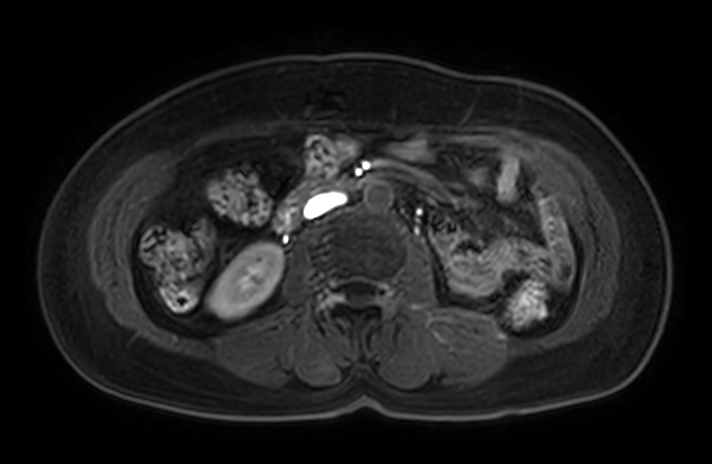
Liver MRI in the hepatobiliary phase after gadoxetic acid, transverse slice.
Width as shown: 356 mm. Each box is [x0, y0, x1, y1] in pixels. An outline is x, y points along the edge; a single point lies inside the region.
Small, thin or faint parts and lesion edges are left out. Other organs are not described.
The right back muscle group (paraspinal) is seen at outline 304,322 313,322 320,336 330,333 331,322 351,338 353,355 349,365 337,366 339,381 302,383 294,368 286,367 287,379 281,385 258,385 232,373 218,357 222,338 283,332. The left back muscle group (paraspinal) lies at outline 424,314 503,342 503,363 473,383 442,383 438,376 443,369 430,373 417,387 384,381 378,373 380,338 394,324 397,338 402,320.